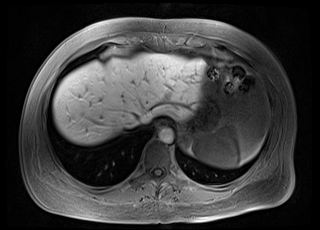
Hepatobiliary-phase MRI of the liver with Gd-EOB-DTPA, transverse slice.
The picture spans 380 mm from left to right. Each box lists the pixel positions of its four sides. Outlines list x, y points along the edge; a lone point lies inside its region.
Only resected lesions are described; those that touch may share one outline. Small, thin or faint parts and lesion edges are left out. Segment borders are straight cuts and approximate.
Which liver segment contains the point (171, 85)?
Couinaud segment II.
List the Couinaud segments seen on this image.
Couinaud segments I, II, IV, VII and VIII.
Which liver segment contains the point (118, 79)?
Couinaud segment IV.
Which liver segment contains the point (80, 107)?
Couinaud segment VIII.